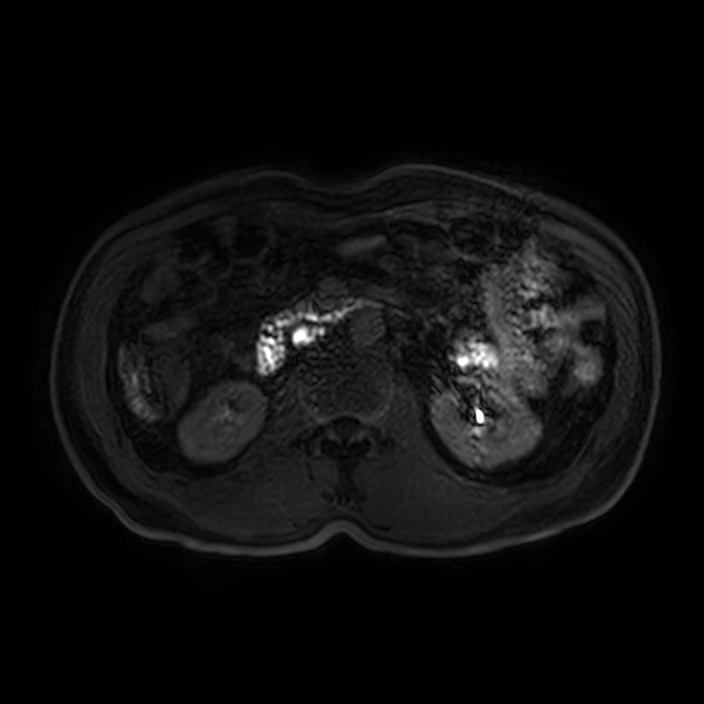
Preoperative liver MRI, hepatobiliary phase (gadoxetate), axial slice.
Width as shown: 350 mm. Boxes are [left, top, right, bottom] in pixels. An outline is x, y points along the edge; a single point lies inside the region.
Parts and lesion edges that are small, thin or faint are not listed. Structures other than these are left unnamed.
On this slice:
- Right paraspinal musculature: [192, 452, 341, 531]
- Left paraspinal musculature: [352, 450, 511, 539]